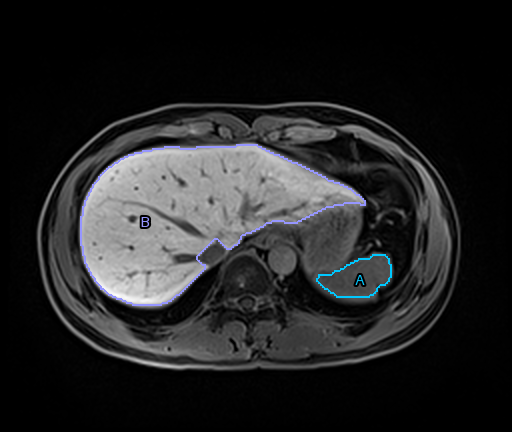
Gd-EOB-DTPA MRI, hepatobiliary phase, before liver resection, axial slice, with lettered outlines.
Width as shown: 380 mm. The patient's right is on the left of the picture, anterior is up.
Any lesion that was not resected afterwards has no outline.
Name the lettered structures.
A: spleen
B: liver